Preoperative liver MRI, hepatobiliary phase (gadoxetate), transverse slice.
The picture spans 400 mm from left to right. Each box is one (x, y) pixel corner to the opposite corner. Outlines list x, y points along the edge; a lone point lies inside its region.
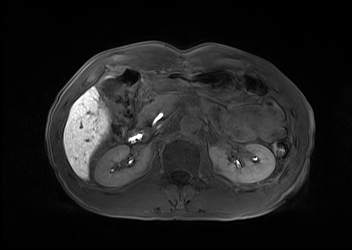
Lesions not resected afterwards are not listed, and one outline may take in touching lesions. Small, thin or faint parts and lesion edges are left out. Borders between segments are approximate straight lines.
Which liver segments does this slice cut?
S5 and S6.
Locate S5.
Outline 93,85 95,85 109,115 110,125 108,130 104,133 100,133 68,117 74,102.
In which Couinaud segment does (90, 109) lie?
S5.
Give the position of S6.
Outline 68,118 104,135 103,139 90,157 88,180 80,177 72,169 65,154 63,134.